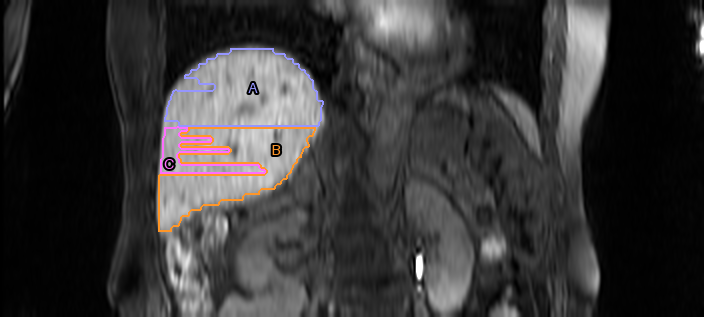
Preoperative liver MRI, hepatobiliary phase (gadoxetate), coronal reformat, with regions outlined and lettered.
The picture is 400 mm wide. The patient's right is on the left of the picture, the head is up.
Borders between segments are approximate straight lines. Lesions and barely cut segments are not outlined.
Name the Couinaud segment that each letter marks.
A: segment VII
B: segment VI
C: segment V